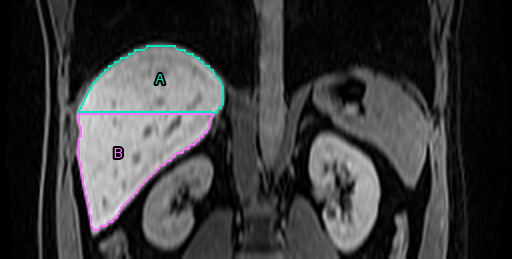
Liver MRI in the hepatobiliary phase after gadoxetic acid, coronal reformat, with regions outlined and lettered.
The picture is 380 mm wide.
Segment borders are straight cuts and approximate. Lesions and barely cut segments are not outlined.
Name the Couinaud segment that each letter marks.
A: segment 7
B: segment 6